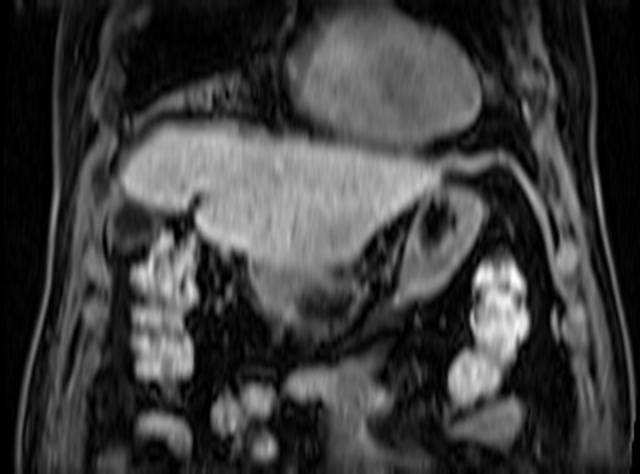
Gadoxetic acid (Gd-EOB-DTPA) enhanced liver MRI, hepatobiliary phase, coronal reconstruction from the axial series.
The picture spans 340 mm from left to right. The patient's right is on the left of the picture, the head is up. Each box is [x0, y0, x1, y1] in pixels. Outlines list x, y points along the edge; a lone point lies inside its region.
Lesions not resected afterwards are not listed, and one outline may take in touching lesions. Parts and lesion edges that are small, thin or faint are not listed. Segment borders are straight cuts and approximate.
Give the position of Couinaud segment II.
Outline 265,138 306,138 309,145 362,145 365,151 402,151 405,158 416,158 419,165 438,165 439,170 242,170.
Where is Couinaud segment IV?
Outline 163,125 232,125 241,138 262,138 263,143 248,164 225,179 220,190 191,196 184,210 167,216 158,203 139,203 136,196 129,196 124,182 133,151.
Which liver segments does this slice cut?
Couinaud segments II, III and IV.
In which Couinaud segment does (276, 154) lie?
Couinaud segment II.